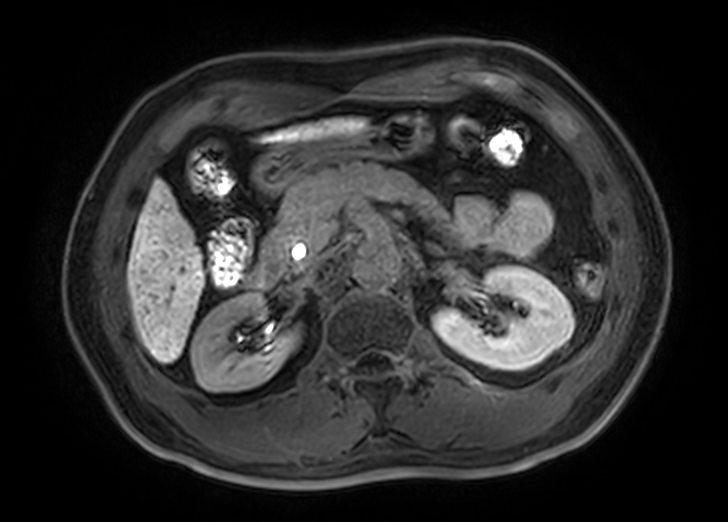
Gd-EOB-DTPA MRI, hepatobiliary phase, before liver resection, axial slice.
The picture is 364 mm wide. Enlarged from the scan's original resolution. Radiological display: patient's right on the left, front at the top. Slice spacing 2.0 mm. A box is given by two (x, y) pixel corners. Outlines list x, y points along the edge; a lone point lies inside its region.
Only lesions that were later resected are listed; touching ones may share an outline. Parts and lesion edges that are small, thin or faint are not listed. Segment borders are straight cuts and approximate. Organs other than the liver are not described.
Couinaud segment III is seen at outline (330, 118) (359, 120) (361, 127) (347, 133) (309, 139) (268, 139) (282, 130). Couinaud segment V lies at outline (156, 180) (167, 186) (181, 217) (191, 228) (201, 258) (201, 273) (128, 279) (136, 226). Couinaud segment VI: outline (188, 274) (201, 274) (203, 280) (193, 319) (179, 355) (171, 361) (160, 361) (146, 347) (138, 331) (128, 280).